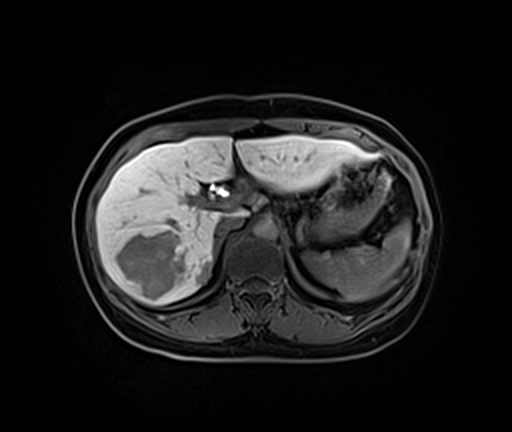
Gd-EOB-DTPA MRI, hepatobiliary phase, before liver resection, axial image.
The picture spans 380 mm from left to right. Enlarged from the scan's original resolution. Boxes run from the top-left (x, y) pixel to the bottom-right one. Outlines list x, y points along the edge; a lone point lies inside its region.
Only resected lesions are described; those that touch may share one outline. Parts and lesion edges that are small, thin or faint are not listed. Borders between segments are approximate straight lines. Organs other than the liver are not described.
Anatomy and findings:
- S3: (291, 162)
- S4: (210, 157)
- S5: (153, 187)
- S6: (158, 262)
- Hepatic lesion: (116, 230) to (185, 299) and (196, 260) to (211, 283); lying in S6; 54 mm across on this slice (largest piece); darker than the surrounding parenchyma